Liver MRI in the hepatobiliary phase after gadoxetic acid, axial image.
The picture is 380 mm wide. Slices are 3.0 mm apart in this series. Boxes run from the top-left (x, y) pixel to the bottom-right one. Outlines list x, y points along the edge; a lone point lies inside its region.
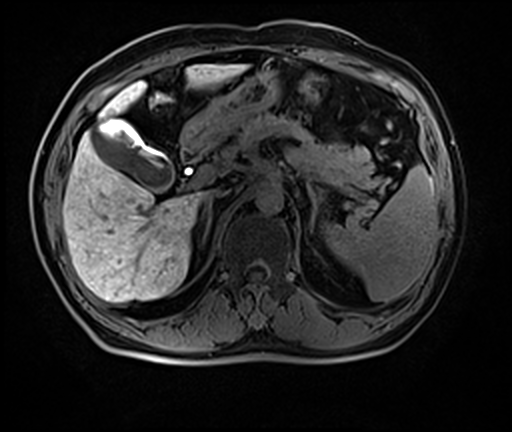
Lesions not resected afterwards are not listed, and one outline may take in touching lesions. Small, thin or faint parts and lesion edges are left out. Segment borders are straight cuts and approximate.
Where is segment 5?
Outline 84,134 87,134 97,157 106,166 147,190 153,196 156,206 172,198 193,196 197,200 195,215 155,225 110,229 68,237 64,229 64,196 78,144.
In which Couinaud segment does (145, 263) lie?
Segment 6.
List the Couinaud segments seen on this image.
Segments 3, 4, 5 and 6.